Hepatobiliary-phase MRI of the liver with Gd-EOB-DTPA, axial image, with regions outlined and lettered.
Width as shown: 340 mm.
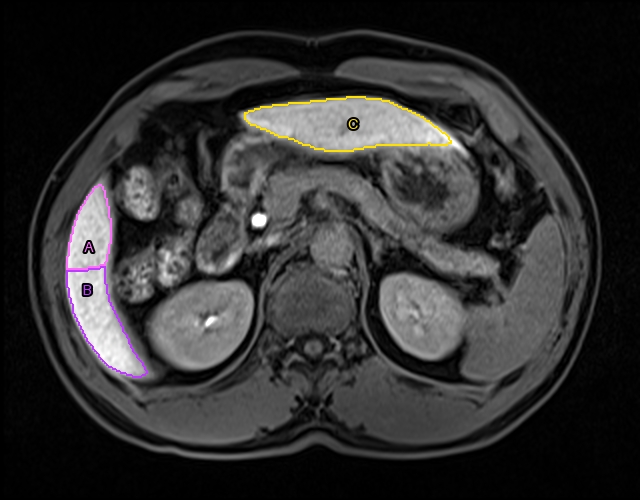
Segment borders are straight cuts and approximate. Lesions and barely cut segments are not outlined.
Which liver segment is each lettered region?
A: segment V (right anterior section, inferior)
B: segment VI (right posterior section, inferior)
C: segment III (left lateral section, inferior)